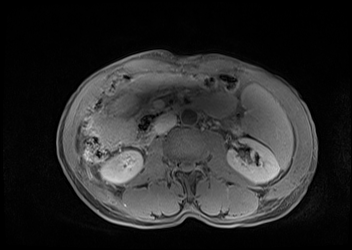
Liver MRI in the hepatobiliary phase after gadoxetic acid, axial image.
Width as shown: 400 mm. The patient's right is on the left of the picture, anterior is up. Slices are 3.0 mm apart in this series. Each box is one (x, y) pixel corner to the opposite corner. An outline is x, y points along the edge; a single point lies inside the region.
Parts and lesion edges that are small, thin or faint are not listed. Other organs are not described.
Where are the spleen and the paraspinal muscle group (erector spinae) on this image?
Spleen: (241, 84) to (292, 168). The right paraspinal muscle group (erector spinae) occupies (122, 181) to (181, 219). The left paraspinal muscle group (erector spinae) lies at (195, 180) to (254, 218).